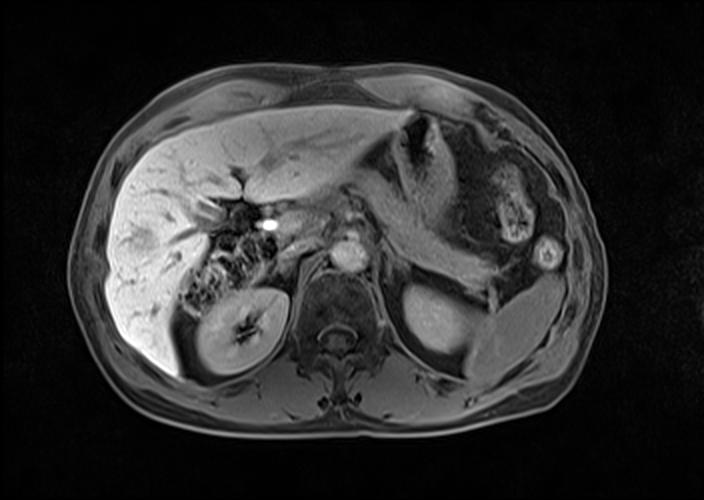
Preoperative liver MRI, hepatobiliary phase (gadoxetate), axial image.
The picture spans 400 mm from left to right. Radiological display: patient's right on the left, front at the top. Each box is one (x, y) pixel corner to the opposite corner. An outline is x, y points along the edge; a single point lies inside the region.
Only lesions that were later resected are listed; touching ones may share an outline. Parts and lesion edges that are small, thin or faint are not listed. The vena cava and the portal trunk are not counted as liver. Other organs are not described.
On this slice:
- Liver: outline 328,104 415,111 405,125 372,139 339,177 309,197 252,203 244,197 249,173 237,176 241,197 179,196 179,209 207,234 207,249 183,272 175,294 171,341 181,377 164,373 122,339 104,297 106,238 116,196 128,172 152,148 202,124 254,110
- Spleen: outline 544,278 557,278 563,293 553,308 551,321 547,322 535,345 512,361 495,379 472,377 468,373 472,346 488,320
- Right paraspinal muscle group: (214, 364) to (329, 419)
- Left paraspinal muscle group: (346, 360) to (463, 419)
No lesion that was later resected is cut by this slice.